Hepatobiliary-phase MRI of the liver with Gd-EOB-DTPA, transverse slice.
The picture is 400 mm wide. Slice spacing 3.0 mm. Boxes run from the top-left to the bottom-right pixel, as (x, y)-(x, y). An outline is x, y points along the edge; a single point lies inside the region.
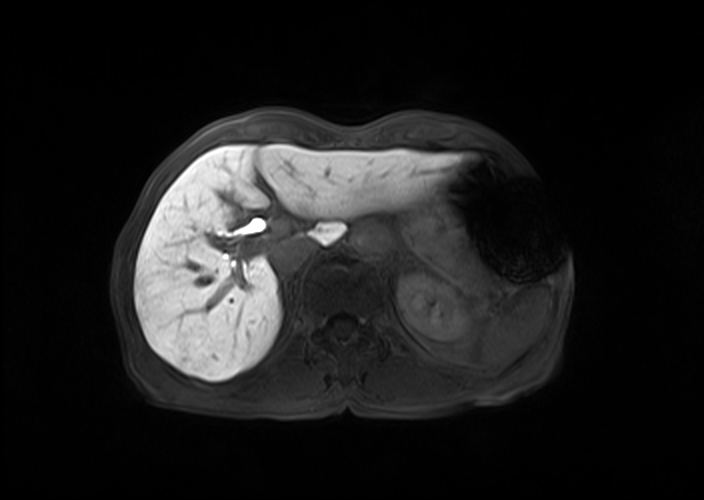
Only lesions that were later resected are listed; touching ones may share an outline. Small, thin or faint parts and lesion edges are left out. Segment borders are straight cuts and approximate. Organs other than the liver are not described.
Segment I: outline (318, 222) (343, 222) (347, 231) (340, 235) (331, 245) (322, 245) (308, 235) (308, 232). Segment III lies at outline (276, 142) (289, 142) (300, 148) (391, 150) (394, 146) (411, 146) (426, 152) (469, 152) (471, 157) (456, 167) (419, 205) (390, 209) (347, 223) (310, 221) (294, 215) (258, 173) (256, 148) (260, 144). Segment IV: outline (226, 144) (251, 144) (257, 150) (253, 166) (255, 185) (269, 198) (267, 207) (242, 205) (221, 189) (217, 192) (218, 201) (182, 177) (190, 162). Segment V is seen at outline (180, 178) (185, 178) (221, 204) (235, 247) (252, 258) (265, 256) (273, 273) (134, 291) (136, 262) (146, 232) (158, 206). Segment VI is seen at outline (256, 274) (273, 274) (283, 304) (283, 317) (271, 347) (255, 365) (225, 381) (208, 381) (182, 373) (148, 343) (138, 319) (134, 292).